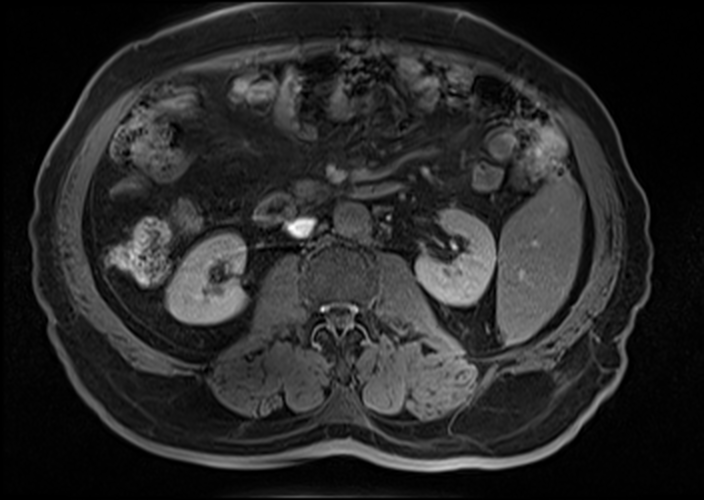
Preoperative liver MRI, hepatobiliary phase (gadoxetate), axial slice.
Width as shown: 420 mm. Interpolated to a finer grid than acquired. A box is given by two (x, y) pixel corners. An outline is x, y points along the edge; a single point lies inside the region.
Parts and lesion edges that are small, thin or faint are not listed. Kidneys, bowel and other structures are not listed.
{"spleen": "outline (552, 184) (567, 184) (575, 190) (579, 221) (573, 263) (569, 264) (565, 285) (561, 286) (557, 301) (541, 316) (535, 329) (523, 335) (510, 335) (504, 329) (500, 313) (504, 228) (542, 188)", "right paraspinal muscle group (erector spinae)": "outline (280, 346) (317, 354) (329, 364) (329, 383) (323, 390) (321, 405) (294, 413) (280, 403) (277, 411) (258, 417) (244, 415) (224, 405) (214, 395) (212, 378) (216, 368) (238, 360) (251, 362) (271, 354)", "left paraspinal muscle group (erector spinae)": "outline (382, 338) (394, 348) (417, 346) (428, 358) (449, 356) (473, 362) (477, 366) (475, 389) (429, 421) (420, 421) (409, 409) (384, 413) (368, 407) (364, 386) (358, 379) (358, 360) (370, 344) (379, 348)"}